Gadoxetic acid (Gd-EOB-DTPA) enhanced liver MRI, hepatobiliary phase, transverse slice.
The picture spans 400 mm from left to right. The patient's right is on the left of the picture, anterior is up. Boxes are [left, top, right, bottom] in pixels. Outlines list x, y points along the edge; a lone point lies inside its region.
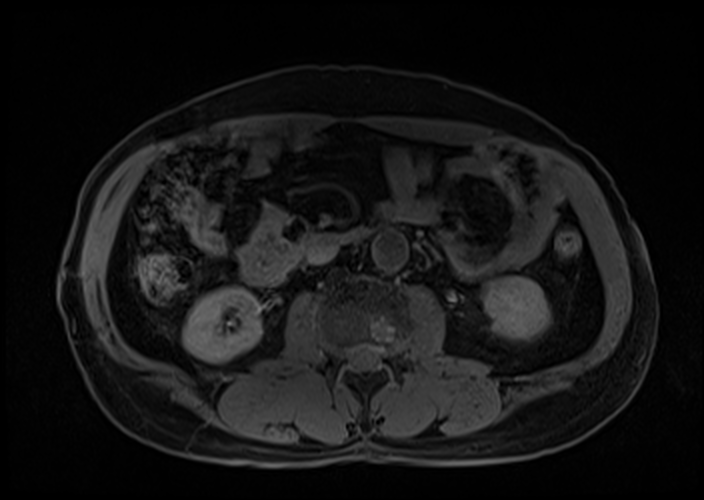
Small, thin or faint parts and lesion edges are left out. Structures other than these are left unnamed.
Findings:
- Right back muscle group (paraspinal): [220, 378, 359, 445]
- Left back muscle group (paraspinal): [374, 378, 501, 439]